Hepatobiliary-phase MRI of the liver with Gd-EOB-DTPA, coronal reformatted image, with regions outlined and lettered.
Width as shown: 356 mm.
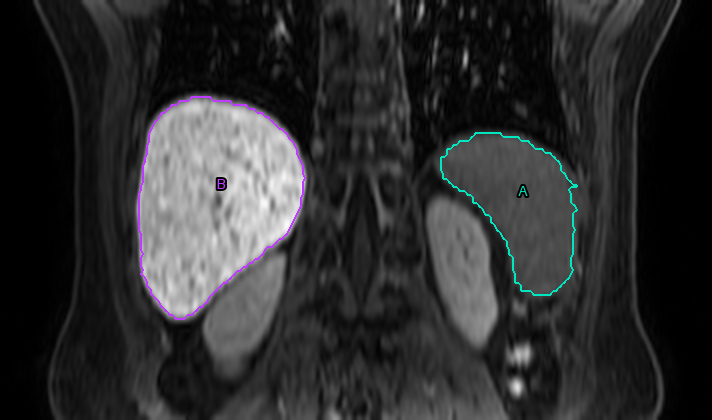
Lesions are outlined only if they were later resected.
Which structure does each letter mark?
A: spleen
B: liver